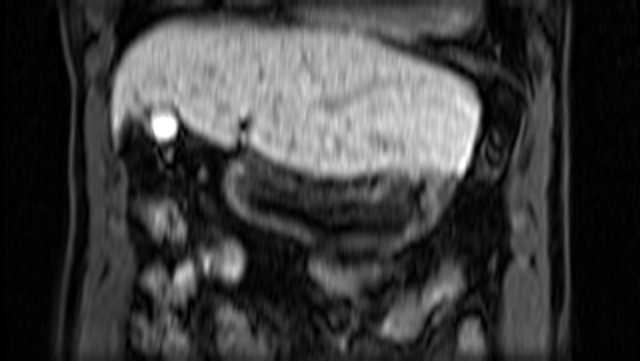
Liver MRI in the hepatobiliary phase after gadoxetic acid, coronal reformatted image.
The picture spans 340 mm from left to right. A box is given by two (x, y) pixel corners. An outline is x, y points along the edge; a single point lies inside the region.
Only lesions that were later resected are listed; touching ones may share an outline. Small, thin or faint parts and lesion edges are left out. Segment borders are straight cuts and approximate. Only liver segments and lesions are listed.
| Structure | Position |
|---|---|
| segment 2 | outline (305, 28) (350, 28) (353, 34) (368, 34) (379, 45) (390, 45) (403, 56) (414, 56) (417, 62) (428, 62) (431, 68) (454, 73) (469, 86) (471, 94) (283, 95) (302, 54) |
| segment 3 | outline (281, 95) (472, 95) (477, 102) (477, 128) (469, 156) (458, 168) (365, 168) (362, 174) (315, 174) (312, 168) (277, 163) (274, 157) (267, 157) (254, 145) (254, 119) (268, 113) |
| segment 4 | outline (181, 17) (187, 23) (303, 29) (301, 54) (287, 88) (261, 117) (241, 119) (232, 146) (219, 146) (208, 134) (197, 134) (169, 101) (132, 111) (150, 83) (144, 35) (161, 23) (178, 23) |
| segment 8 | outline (137, 39) (143, 39) (149, 83) (130, 112) (112, 112) (116, 74) (126, 52) |